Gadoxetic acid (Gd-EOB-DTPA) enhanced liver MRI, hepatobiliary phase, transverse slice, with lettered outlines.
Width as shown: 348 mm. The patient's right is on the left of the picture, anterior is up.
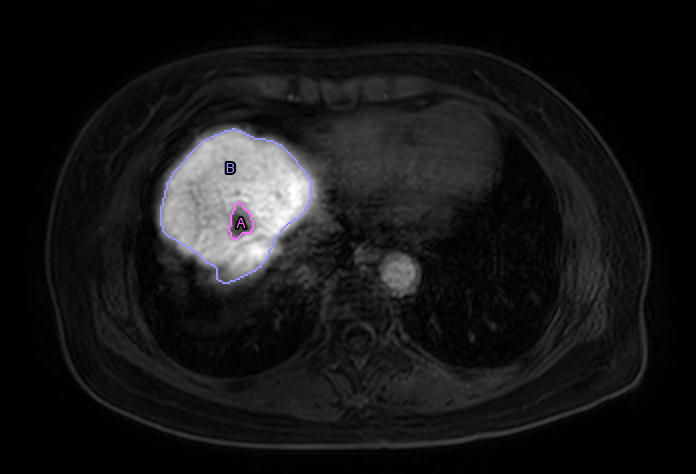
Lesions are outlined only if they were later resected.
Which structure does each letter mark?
A: focal liver lesion (later resected)
B: liver